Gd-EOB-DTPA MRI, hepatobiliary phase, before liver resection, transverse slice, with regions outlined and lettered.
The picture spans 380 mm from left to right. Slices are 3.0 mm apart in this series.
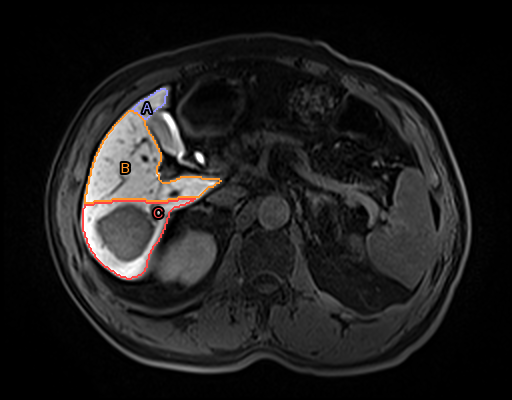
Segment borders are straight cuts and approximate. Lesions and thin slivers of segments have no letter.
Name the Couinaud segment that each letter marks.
A: S4
B: S5
C: S6